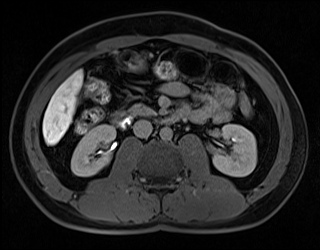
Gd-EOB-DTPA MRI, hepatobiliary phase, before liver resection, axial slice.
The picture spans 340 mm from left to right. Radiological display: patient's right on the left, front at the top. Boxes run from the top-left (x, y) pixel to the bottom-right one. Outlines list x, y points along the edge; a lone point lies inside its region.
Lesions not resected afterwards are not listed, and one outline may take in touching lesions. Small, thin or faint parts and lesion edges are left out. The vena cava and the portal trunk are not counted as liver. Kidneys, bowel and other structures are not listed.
{"liver": "outline 78,70 81,70 82,72 82,80 75,95 70,121 63,134 55,143 48,143 43,133 43,120 47,107 56,90", "right back muscle group (paraspinal)": "(79, 186) to (157, 222)", "left back muscle group (paraspinal)": "(165, 189) to (243, 220)"}
No resected lesion lies on this slice.